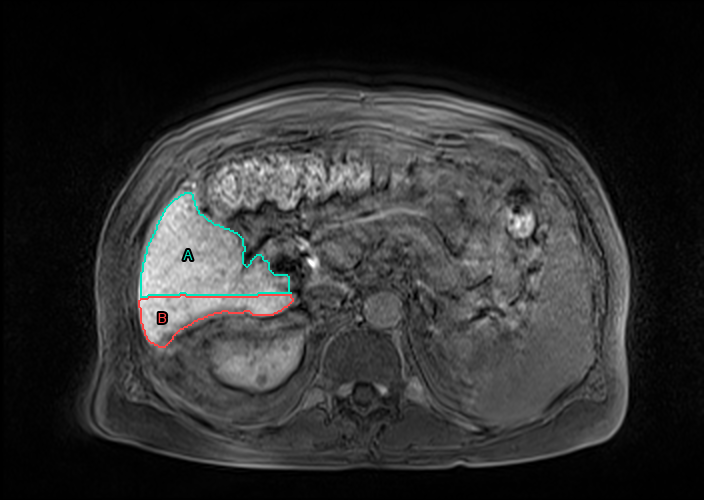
Hepatobiliary-phase MRI of the liver with Gd-EOB-DTPA, transverse slice, with regions outlined and lettered.
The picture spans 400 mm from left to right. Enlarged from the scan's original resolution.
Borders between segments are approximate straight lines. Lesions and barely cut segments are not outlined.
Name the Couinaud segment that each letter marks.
A: segment V (right anterior section, inferior)
B: segment VI (right posterior section, inferior)